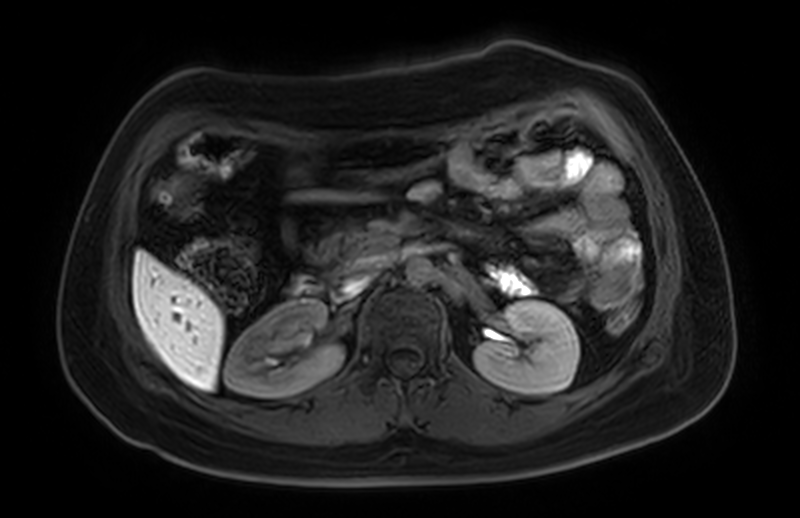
Hepatobiliary-phase MRI of the liver with Gd-EOB-DTPA, axial slice.
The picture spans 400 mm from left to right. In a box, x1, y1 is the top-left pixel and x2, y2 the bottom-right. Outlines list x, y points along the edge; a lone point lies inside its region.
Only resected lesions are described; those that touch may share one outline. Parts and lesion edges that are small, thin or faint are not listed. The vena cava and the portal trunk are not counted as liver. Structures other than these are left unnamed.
Located structures:
- Liver: outline 136,252 149,254 164,268 193,284 215,306 223,331 211,389 182,379 146,337 132,287
- Right back muscle group (paraspinal): outline 380,382 391,384 397,396 397,411 383,422 379,435 357,443 294,439 260,431 238,417 282,406 299,406 315,412 316,404 324,396 336,392 345,392 348,404 371,402 374,388
- Left back muscle group (paraspinal): outline 450,386 459,386 480,398 495,398 514,412 548,406 567,409 551,425 509,441 468,443 457,435 432,437 426,431 428,422 416,419 412,400 424,390 437,390 437,397 443,402
This slice passes through no resected lesion.